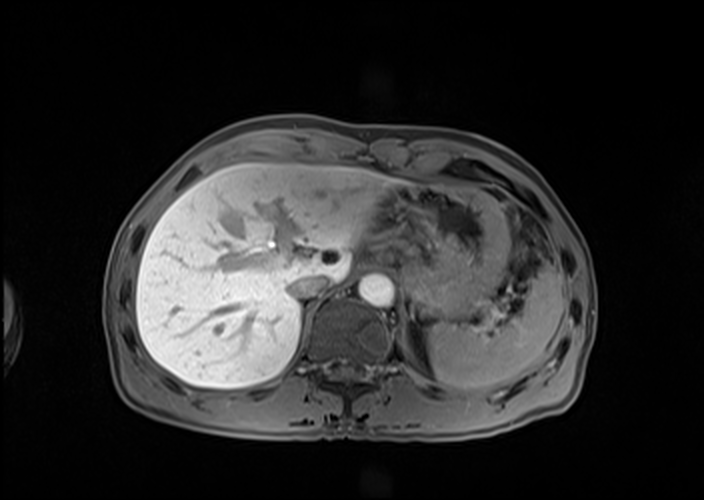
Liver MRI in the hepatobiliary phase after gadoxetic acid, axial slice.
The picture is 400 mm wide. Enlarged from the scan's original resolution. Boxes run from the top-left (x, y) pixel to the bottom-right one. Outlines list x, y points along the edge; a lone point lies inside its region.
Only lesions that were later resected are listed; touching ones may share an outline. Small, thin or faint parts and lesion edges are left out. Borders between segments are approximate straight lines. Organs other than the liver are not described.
Couinaud segment I occupies outline 318,250 351,252 349,275 339,283 330,281 327,275 308,275 307,277 298,277 294,281 290,273 292,264 300,260 313,258 318,253. Couinaud segment III occupies outline 302,166 359,168 391,178 395,183 377,200 351,243 339,249 316,249 308,245 308,236 296,223 296,192. Couinaud segment IV occupies outline 256,162 301,166 295,192 295,213 285,205 278,205 269,212 273,228 271,241 259,251 250,249 249,245 180,201 192,186 220,168. Couinaud segment V is seen at outline 178,200 249,246 250,250 255,250 256,254 273,260 291,274 293,285 283,293 140,329 136,315 136,282 142,254 152,230. Couinaud segment VI lies at outline 284,292 301,306 297,345 287,365 267,381 249,387 192,385 158,365 142,343 140,330 144,328.
No resected lesion lies on this slice.